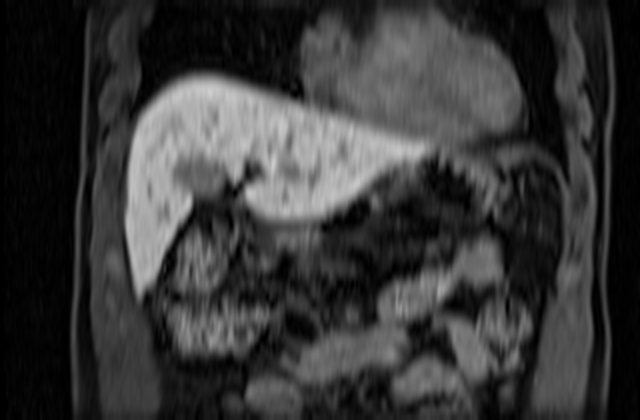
Gadoxetic acid (Gd-EOB-DTPA) enhanced liver MRI, hepatobiliary phase, coronal reformat.
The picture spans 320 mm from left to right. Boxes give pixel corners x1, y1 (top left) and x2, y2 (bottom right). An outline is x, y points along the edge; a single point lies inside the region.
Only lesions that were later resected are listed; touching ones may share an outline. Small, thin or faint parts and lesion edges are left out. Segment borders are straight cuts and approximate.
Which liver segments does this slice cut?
Segments II, III, IV, V and VIII.
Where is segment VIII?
Outline 147,105 155,106 155,111 153,117 149,120 149,124 159,127 159,131 163,134 163,138 169,141 168,146 130,146 132,127 136,124 136,120 142,117 142,113 146,110.
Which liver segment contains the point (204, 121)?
Segment IV.
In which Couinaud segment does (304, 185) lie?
Segment III.
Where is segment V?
Outline 169,146 181,155 171,180 178,182 181,189 191,190 189,208 193,215 175,225 171,250 159,278 153,281 144,300 135,300 124,222 128,155 130,147.